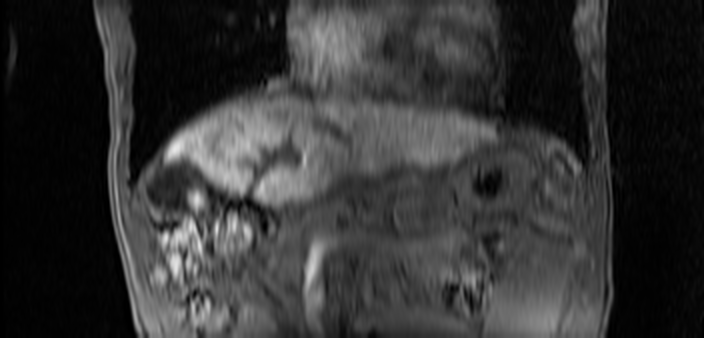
Liver MRI in the hepatobiliary phase after gadoxetic acid, coronal reconstruction from the axial series.
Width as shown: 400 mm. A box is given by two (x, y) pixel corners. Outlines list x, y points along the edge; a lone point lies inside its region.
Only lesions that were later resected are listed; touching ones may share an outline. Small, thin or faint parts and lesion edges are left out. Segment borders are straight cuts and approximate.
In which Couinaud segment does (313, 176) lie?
Couinaud segment III.
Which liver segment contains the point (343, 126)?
Couinaud segment II.
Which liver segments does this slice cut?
Couinaud segments II, III, IV and VIII.
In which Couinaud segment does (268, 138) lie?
Couinaud segment IV.